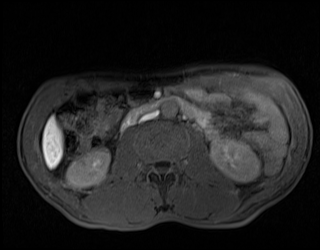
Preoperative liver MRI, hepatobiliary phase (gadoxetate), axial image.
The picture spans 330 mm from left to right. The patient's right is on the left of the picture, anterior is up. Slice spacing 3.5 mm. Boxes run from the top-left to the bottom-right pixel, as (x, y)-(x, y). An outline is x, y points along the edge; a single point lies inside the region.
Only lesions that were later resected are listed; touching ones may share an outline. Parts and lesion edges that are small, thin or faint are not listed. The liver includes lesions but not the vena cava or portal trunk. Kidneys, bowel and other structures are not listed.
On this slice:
- Liver: outline (52, 115) (55, 117) (64, 142) (63, 155) (58, 166) (54, 169) (50, 169) (46, 165) (42, 148) (44, 128)
- Right paraspinal musculature: (136, 203)
- Left paraspinal musculature: (198, 201)
No resected lesion lies on this slice.